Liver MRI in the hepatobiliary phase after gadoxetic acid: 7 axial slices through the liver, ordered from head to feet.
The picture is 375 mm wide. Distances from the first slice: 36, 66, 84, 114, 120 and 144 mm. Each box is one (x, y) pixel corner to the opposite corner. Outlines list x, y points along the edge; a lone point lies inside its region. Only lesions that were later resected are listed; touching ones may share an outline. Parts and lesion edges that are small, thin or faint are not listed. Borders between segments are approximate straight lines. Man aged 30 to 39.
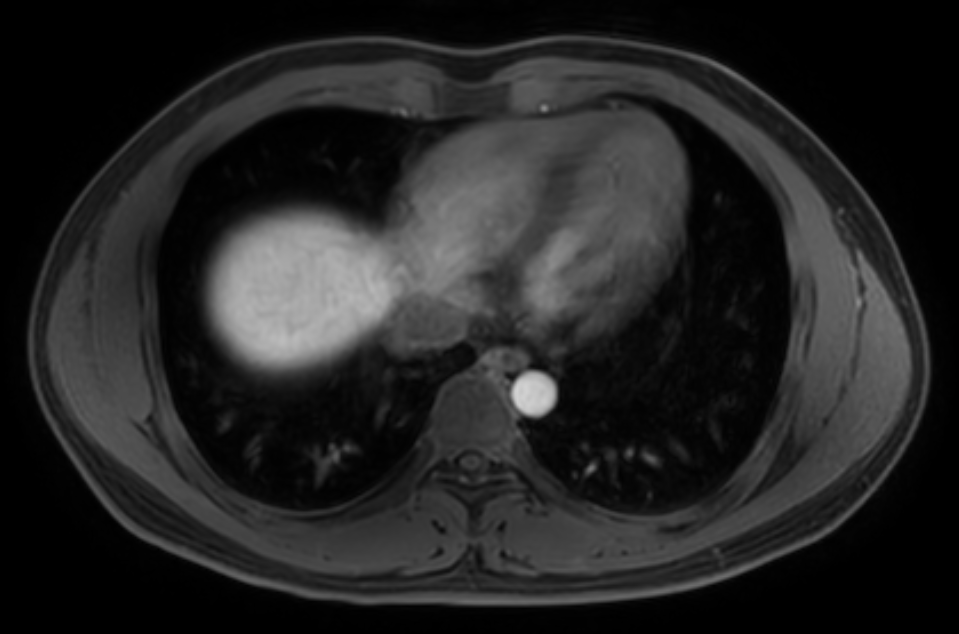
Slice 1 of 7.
Seen here: segments IV and VIII.
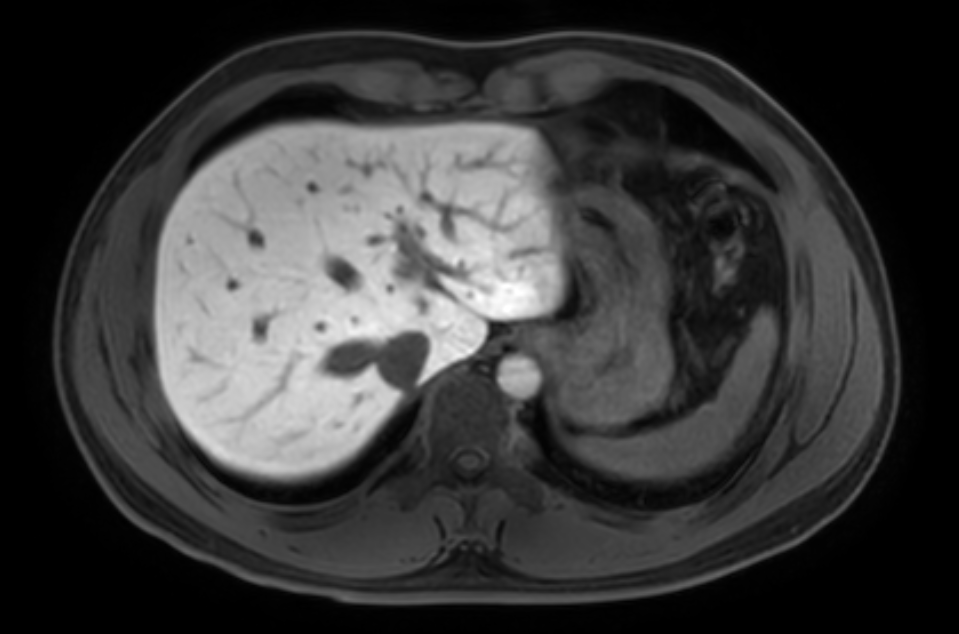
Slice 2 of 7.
Seen here: segments I, II, IV, VII and VIII.
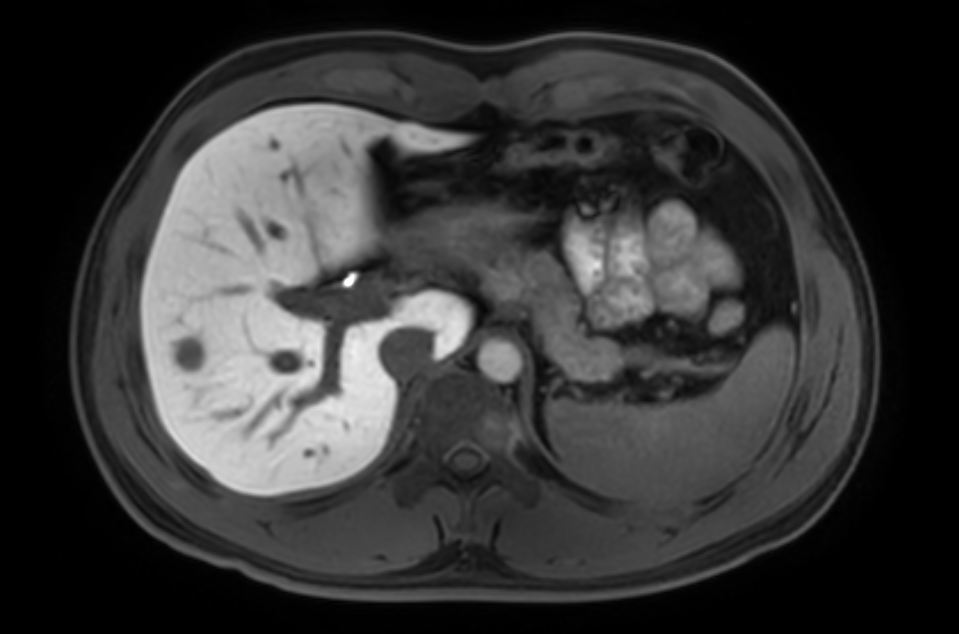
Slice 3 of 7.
Seen here: segments I, III, IV, V and VI. Hepatic lesion at (173, 338) to (204, 373), lying in segment V, extending into segment VI, measuring 15 mm on this slice, hypointense to the surrounding liver.
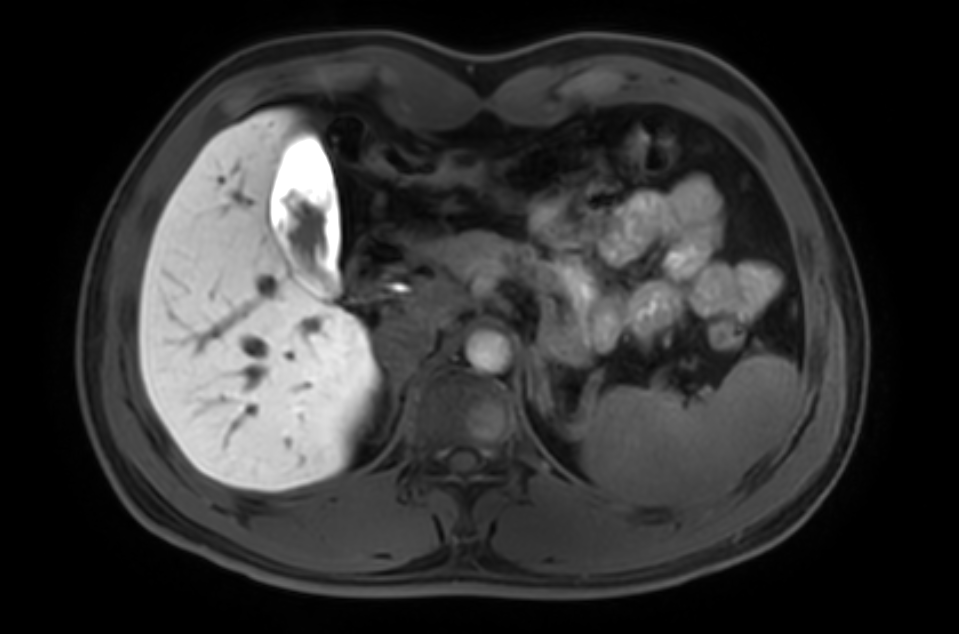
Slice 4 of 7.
Seen here: segments IV, V and VI.
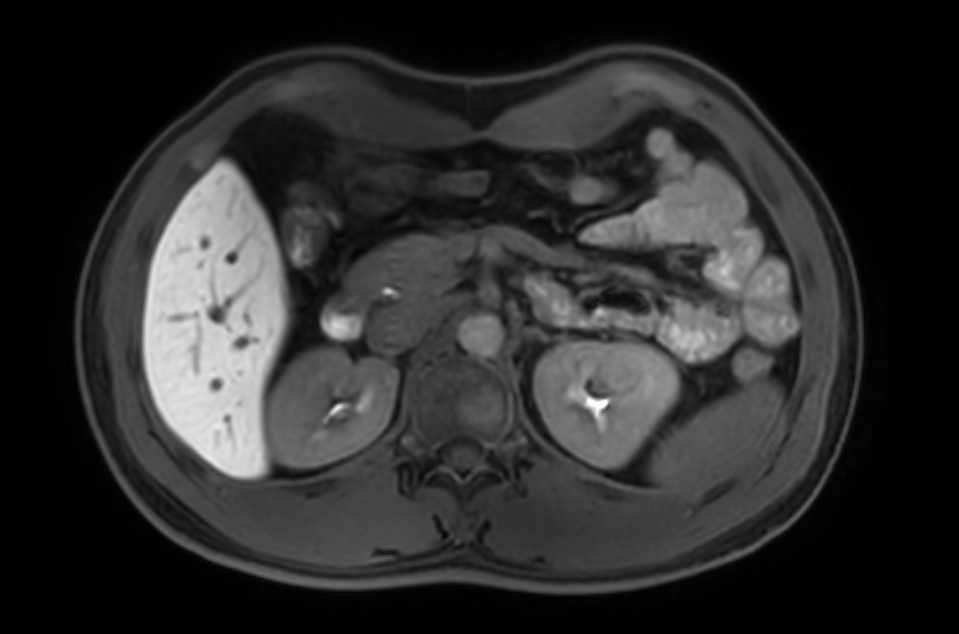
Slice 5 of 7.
Seen here: segments V and VI.
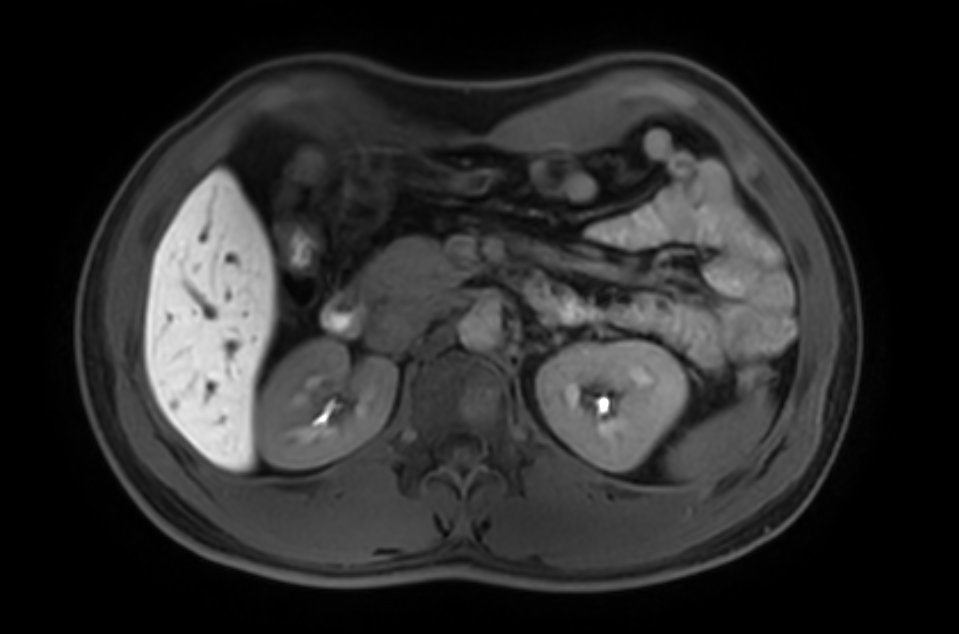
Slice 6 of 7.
Seen here: segments V and VI.
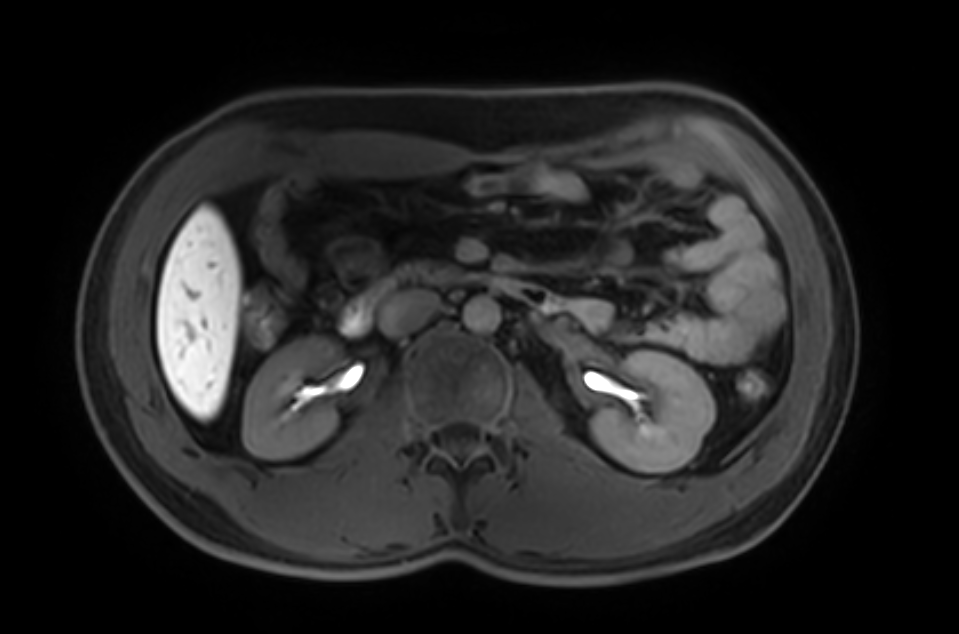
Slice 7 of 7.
Seen here: the liver.
Summary: hepatic lesion in segment V with extension into segment VI, up to 15 mm across; later resected. Pathology after resection: inflammatory follicular dendritic cell sarcoma.